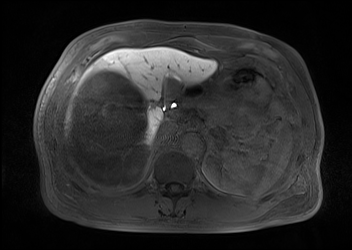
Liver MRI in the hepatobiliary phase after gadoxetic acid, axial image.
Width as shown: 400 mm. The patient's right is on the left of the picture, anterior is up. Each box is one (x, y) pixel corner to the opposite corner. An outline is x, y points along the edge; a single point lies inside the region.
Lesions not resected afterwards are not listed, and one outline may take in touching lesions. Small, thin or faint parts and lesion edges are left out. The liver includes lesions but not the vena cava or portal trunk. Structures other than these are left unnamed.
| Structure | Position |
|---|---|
| liver | (64, 47) to (217, 193) |
| spleen | outline 286,134 288,135 289,139 289,153 288,157 286,158 284,168 281,170 279,176 267,189 258,190 257,186 261,178 264,176 266,165 268,164 274,149 280,144 |
| lesion | (64, 67) to (151, 190); 144 mm across on this slice; darker than the surrounding parenchyma |